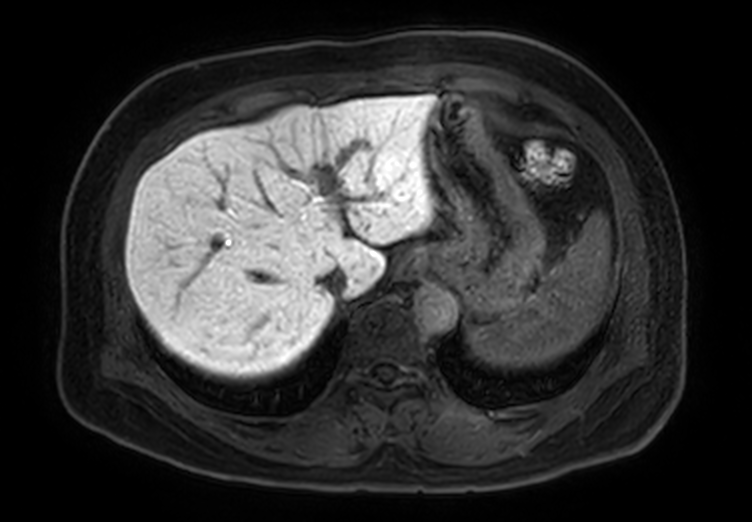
Gadoxetic acid (Gd-EOB-DTPA) enhanced liver MRI, hepatobiliary phase, transverse slice.
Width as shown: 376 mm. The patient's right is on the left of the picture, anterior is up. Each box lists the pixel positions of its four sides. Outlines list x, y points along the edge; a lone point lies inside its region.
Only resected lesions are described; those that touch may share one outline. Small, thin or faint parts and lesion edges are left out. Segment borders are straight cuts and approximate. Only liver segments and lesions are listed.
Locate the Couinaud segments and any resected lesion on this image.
Couinaud segment I lies at left=326, top=236, right=385, bottom=295. Couinaud segment II occupies left=318, top=96, right=433, bottom=245. Couinaud segment IV lies at outline (292, 106) (317, 108) (325, 138) (329, 163) (313, 168) (313, 181) (319, 195) (335, 204) (343, 224) (343, 235) (334, 235) (327, 242) (327, 261) (204, 137) (210, 130) (267, 120). Couinaud segment VII occupies left=126, top=268, right=333, bottom=375. Couinaud segment VIII: outline (200, 134) (331, 266) (327, 273) (319, 279) (304, 281) (126, 267) (128, 224) (140, 178) (180, 144).